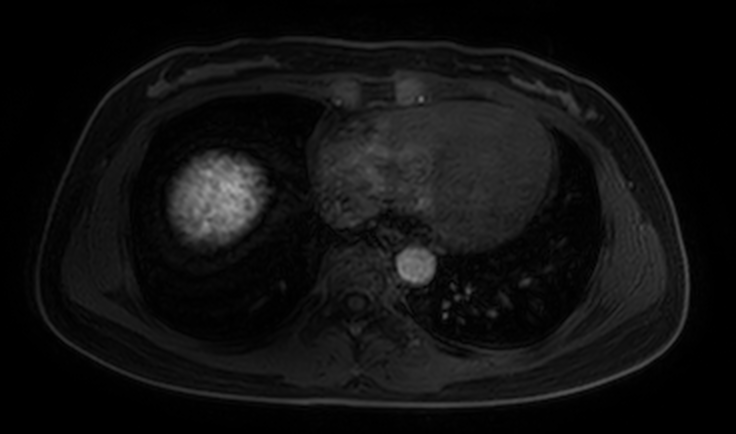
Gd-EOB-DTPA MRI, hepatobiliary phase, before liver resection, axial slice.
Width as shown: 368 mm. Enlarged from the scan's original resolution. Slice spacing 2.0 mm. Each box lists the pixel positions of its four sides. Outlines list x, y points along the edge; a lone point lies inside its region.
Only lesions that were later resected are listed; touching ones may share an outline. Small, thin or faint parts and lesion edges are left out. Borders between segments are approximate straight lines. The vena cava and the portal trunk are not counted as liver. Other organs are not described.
{"liver": "outline (206, 152) (229, 152) (251, 160) (263, 176) (265, 192) (257, 217) (237, 239) (215, 249) (190, 243) (180, 233) (170, 209) (170, 192) (176, 178) (196, 156)"}